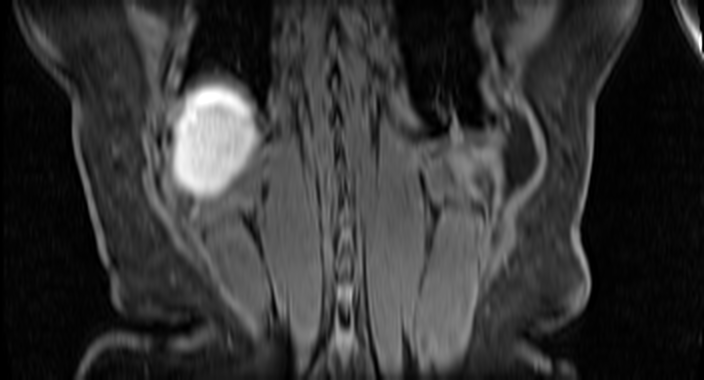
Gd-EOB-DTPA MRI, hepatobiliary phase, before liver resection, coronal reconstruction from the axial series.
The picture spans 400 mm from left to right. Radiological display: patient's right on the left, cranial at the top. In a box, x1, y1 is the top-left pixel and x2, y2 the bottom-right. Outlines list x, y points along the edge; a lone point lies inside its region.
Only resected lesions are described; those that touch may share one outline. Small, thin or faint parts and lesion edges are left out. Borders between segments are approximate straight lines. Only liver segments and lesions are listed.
{"Couinaud segment VI": "(198, 179)", "Couinaud segment VII": "(215, 127)"}